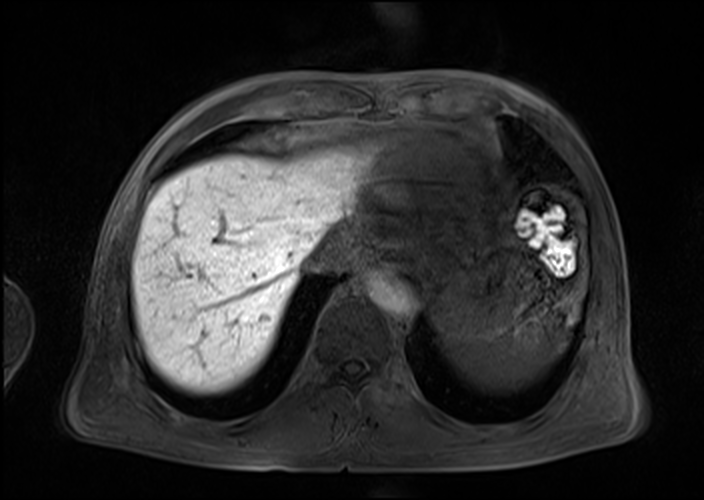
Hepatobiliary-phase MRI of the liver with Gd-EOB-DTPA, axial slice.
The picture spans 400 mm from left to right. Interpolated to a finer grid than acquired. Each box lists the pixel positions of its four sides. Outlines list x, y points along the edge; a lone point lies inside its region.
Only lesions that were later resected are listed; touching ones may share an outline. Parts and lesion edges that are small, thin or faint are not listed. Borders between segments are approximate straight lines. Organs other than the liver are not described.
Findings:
- S2: left=310, top=134, right=471, bottom=243
- S4: outline (220, 156) (257, 156) (286, 164) (309, 158) (325, 224) (319, 241) (312, 247) (182, 171)
- S7: outline (288, 266) (299, 268) (299, 275) (281, 308) (271, 347) (241, 381) (227, 389) (200, 393) (172, 383) (146, 359) (134, 321) (132, 300)
- S8: outline (178, 172) (309, 244) (311, 249) (303, 263) (299, 267) (288, 265) (132, 299) (130, 262) (138, 222) (152, 192)
- Hepatic lesion: left=354, top=136, right=471, bottom=243; in S2; 75 mm across on this slice; hypointense relative to the liver